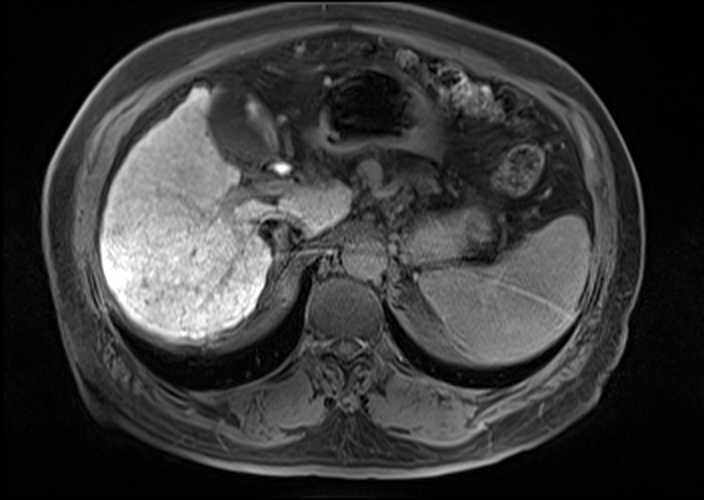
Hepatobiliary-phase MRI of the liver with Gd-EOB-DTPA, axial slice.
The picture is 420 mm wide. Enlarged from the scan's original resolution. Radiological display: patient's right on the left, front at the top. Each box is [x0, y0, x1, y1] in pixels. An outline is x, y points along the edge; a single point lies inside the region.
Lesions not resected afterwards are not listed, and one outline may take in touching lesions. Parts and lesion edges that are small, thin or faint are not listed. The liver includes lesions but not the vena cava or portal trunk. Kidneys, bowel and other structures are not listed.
The liver lies at [100, 88, 271, 341] and [278, 182, 351, 237]. The spleen lies at [422, 216, 587, 361].